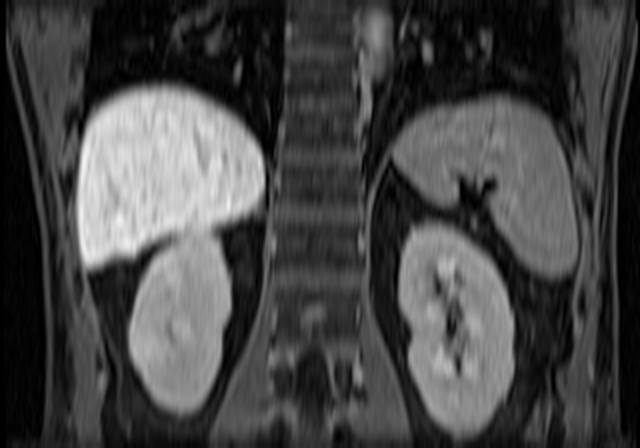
Gd-EOB-DTPA MRI, hepatobiliary phase, before liver resection, coronal reformatted image.
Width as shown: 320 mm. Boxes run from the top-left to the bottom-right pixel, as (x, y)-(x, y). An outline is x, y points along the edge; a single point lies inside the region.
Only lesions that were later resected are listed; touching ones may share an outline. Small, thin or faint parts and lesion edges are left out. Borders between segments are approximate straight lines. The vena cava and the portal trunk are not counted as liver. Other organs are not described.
The liver is seen at (76, 91)-(263, 272). The spleen is seen at (392, 98)-(575, 279).